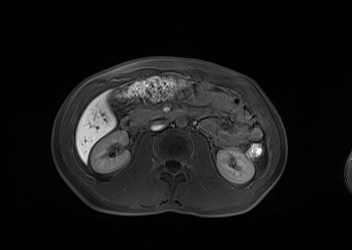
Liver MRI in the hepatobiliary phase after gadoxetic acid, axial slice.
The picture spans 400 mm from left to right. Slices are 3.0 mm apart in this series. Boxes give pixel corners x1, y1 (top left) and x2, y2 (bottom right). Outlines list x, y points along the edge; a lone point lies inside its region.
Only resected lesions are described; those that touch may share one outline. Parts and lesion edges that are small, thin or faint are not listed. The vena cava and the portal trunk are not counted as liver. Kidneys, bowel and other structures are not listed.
The liver is seen at outline 110,89 111,91 107,95 107,101 114,113 116,123 112,129 94,143 88,152 87,164 85,165 78,154 75,143 76,128 81,115 88,107 88,105 98,95. Right paraspinal musculature: (149, 191). The left paraspinal musculature lies at (192, 193).